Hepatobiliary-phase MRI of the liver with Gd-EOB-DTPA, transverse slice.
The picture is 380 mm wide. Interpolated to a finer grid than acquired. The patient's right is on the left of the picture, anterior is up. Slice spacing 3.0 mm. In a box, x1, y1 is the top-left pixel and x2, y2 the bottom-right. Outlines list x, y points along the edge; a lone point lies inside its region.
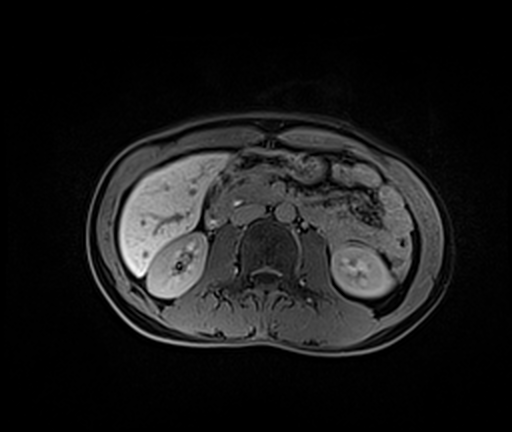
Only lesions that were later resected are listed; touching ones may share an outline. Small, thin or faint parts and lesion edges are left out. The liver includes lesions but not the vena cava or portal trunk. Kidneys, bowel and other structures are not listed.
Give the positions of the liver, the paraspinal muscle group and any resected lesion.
The liver is seen at outline 212,154 223,154 225,163 215,172 203,194 195,225 164,243 151,258 147,269 141,275 136,275 128,267 120,247 120,226 128,198 146,176 190,156. Right paraspinal muscle group: x1=162 y1=294 x2=257 y2=337. The left paraspinal muscle group occupies x1=274 y1=302 x2=373 y2=349.
This slice passes through no resected lesion.